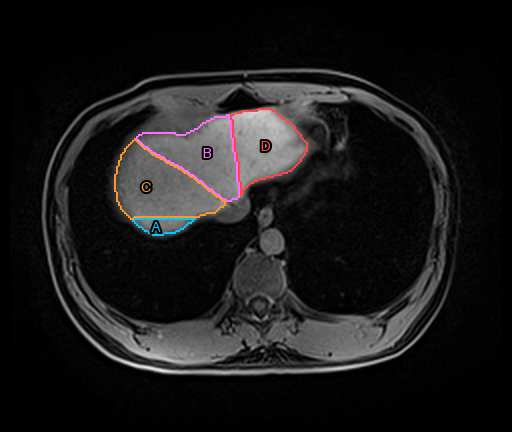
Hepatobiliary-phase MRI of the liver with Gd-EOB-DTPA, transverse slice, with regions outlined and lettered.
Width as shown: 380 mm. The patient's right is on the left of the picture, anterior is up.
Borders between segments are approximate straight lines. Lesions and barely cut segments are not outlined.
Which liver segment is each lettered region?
A: Couinaud segment VII
B: Couinaud segment IV
C: Couinaud segment VIII
D: Couinaud segment II